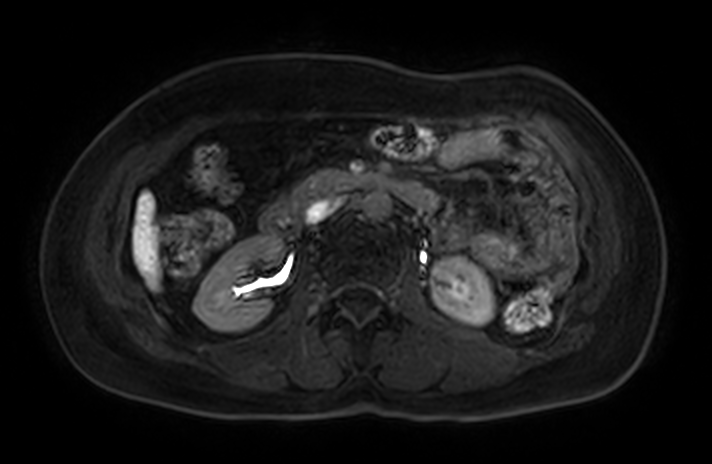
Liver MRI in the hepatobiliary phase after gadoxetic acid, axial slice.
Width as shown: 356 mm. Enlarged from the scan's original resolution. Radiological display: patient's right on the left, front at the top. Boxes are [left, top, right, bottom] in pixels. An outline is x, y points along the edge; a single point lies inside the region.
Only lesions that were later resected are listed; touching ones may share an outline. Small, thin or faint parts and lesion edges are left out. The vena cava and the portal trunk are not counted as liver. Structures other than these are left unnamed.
Liver: outline 142,194 149,194 153,198 153,213 151,214 151,231 155,240 155,279 153,283 148,281 134,255 136,210. The right paraspinal muscle group (erector spinae) occupies outline 300,328 317,328 326,338 341,332 353,342 357,353 341,385 310,389 286,375 285,385 274,391 232,377 212,359 216,350 291,334. The left paraspinal muscle group (erector spinae) occupies outline 414,326 458,342 513,350 521,363 501,381 475,389 446,391 442,384 451,367 431,387 388,389 378,379 386,367 378,344 384,334 409,334.